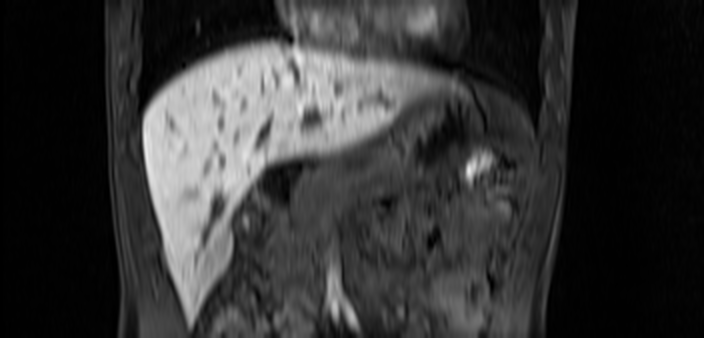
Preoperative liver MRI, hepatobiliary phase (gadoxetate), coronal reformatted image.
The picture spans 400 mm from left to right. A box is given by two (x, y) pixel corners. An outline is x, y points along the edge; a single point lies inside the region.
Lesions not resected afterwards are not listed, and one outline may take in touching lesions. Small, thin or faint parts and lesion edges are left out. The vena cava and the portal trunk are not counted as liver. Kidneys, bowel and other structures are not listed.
{"liver": "outline (229, 42) (292, 42) (317, 53) (432, 63) (437, 74) (455, 77) (425, 112) (429, 120) (424, 126) (401, 126) (397, 120) (372, 142) (344, 152) (309, 152) (296, 163) (259, 168) (233, 207) (231, 262) (201, 302) (190, 331) (178, 286) (164, 262) (162, 233) (146, 188) (142, 112) (165, 79)", "focal liver lesion": "(400, 95)-(433, 126); 23 mm across on this slice; darker than the surrounding parenchyma"}